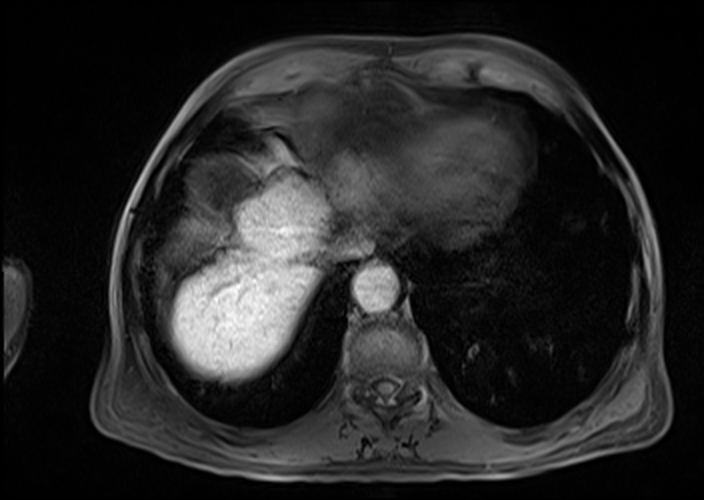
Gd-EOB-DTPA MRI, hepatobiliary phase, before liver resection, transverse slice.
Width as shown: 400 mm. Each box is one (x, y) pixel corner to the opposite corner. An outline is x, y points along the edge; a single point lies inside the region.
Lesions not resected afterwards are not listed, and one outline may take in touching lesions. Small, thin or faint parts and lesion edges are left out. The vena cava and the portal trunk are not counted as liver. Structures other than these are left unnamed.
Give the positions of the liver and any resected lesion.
The liver lies at outline 288,176 319,188 326,198 331,198 331,209 323,229 305,258 305,265 315,272 315,281 293,329 283,347 249,375 224,377 198,371 182,357 174,343 172,324 176,298 190,278 213,266 220,256 236,245 240,206.